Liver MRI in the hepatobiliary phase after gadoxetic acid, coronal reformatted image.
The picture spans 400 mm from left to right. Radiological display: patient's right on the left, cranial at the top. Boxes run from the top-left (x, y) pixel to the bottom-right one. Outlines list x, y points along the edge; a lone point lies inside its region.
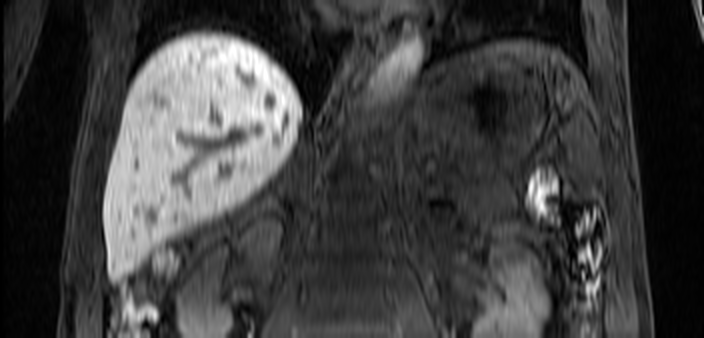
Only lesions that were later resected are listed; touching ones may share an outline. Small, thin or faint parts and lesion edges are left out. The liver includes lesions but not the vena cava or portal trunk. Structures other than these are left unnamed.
Located structures:
- Liver: outline 201,26 244,37 279,64 299,101 301,120 291,151 251,194 245,194 220,216 208,216 206,221 173,231 136,274 111,284 102,202 122,101 128,85 156,48 181,32 198,32
- Spleen: outline 577,111 589,117 593,135 599,143 599,172 592,184 578,183 570,167 566,143 562,141 566,135 566,122